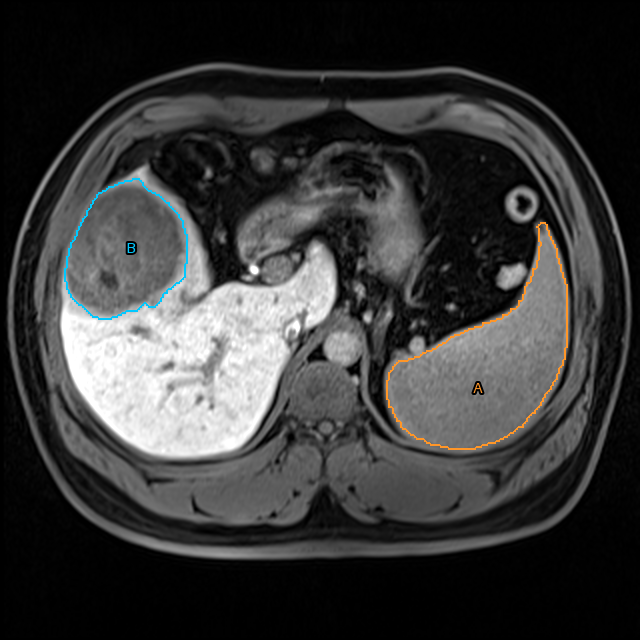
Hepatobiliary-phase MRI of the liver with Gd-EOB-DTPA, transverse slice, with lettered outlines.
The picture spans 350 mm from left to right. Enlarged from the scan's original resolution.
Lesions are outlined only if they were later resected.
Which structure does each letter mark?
A: spleen
B: focal liver lesion (later resected)